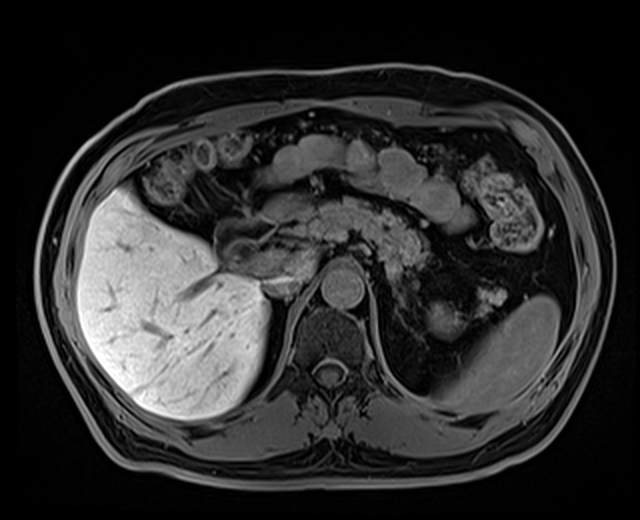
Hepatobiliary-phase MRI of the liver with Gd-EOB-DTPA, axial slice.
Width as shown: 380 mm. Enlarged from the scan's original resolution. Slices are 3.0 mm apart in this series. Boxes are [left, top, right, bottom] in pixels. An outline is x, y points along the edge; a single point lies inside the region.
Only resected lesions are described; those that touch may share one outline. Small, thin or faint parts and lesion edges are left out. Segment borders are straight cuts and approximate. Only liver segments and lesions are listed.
Couinaud segment V: (138, 276). Couinaud segment VI is seen at (199, 369).
No resected lesion lies on this slice.